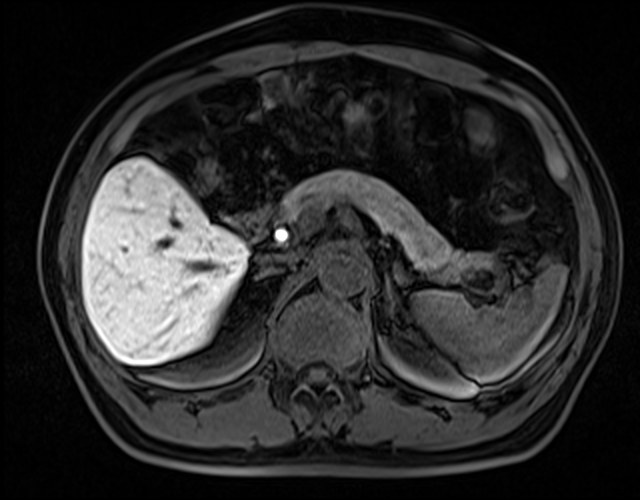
Hepatobiliary-phase MRI of the liver with Gd-EOB-DTPA, axial slice.
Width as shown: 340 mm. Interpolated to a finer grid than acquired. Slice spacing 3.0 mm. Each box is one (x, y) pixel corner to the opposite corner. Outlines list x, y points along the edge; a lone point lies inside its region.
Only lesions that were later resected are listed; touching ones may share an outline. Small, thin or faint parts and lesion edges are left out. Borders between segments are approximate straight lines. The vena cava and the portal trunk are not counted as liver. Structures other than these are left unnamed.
{"liver": "outline 130,156 149,158 195,200 212,224 235,234 249,250 249,267 211,339 193,353 145,367 126,365 106,349 88,317 82,289 82,236 92,198 102,178", "spleen": "outline 552,264 563,264 567,268 567,281 551,323 521,359 493,381 476,381 416,325 414,298 424,290 453,290 476,312 480,308 501,308 504,302 514,299 516,292 533,286 536,278"}
No resected lesion lies on this slice.